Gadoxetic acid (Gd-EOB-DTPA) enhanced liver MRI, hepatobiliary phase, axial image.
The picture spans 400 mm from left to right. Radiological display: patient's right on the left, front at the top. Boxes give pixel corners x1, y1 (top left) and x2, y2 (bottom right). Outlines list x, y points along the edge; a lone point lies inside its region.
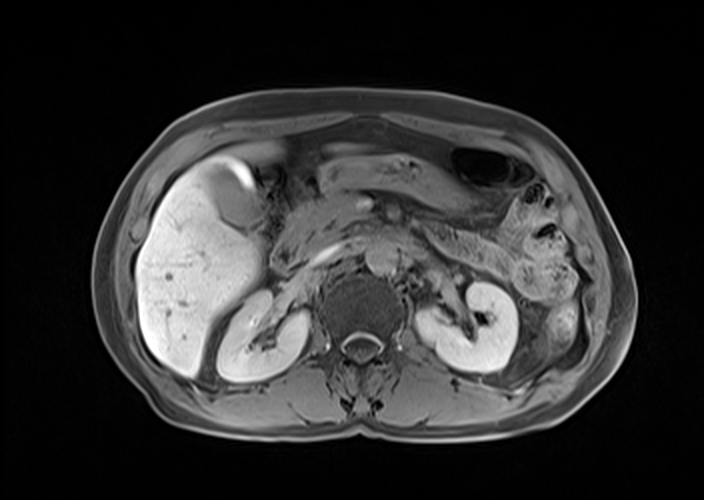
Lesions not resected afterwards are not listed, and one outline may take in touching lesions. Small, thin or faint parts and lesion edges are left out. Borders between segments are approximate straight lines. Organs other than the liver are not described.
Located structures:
- Couinaud segment V: x1=136 y1=166 x2=257 y2=325
- Couinaud segment VI: outline 222,304 225,305 209,322 199,367 193,375 180,373 150,349 142,326